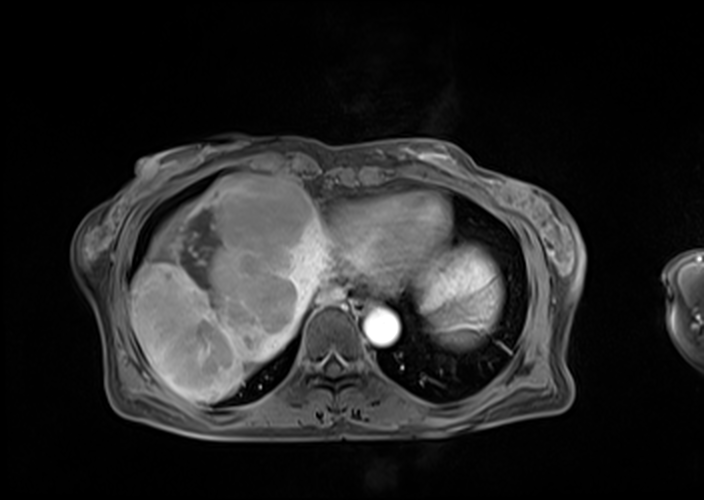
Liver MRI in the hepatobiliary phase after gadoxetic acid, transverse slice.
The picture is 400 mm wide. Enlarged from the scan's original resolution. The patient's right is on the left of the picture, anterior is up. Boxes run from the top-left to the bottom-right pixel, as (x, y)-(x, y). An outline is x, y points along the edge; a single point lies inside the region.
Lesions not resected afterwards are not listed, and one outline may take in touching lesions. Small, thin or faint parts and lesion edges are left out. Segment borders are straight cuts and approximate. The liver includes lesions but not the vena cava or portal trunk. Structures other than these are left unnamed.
{"liver": "outline (230, 174) (259, 174) (295, 180) (309, 198) (323, 228) (325, 265) (311, 303) (285, 347) (254, 367) (233, 395) (217, 403) (196, 403) (176, 395) (152, 369) (130, 323) (130, 296) (134, 278) (152, 251) (158, 228) and outline (464, 252) (471, 252) (489, 264) (489, 281) (485, 287) (471, 293) (456, 293) (444, 299) (431, 313) (420, 313) (422, 294) (429, 294) (438, 274) (445, 272) (452, 262) (463, 258)", "hepatic lesion": "outline (230, 174) (295, 180) (307, 196) (315, 219) (297, 254) (301, 303) (293, 325) (277, 345) (248, 357) (239, 366) (237, 379) (213, 399) (188, 397) (164, 379) (142, 341) (132, 286) (168, 224); located in segments 7 and 8; longest diameter 137 mm here; darker than the surrounding parenchyma"}